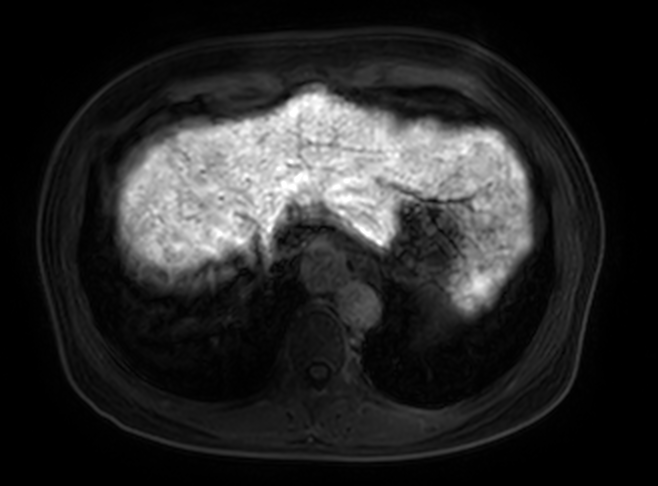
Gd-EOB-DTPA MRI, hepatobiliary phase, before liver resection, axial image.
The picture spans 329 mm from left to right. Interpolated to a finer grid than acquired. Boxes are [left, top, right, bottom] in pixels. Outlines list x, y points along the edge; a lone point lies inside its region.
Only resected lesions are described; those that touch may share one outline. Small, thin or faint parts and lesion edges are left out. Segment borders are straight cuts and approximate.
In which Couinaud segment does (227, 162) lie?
Segment IV (left medial section).
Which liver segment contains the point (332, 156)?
Segment II (left lateral section, superior).
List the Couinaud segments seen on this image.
Segments II, IV, VII and VIII.